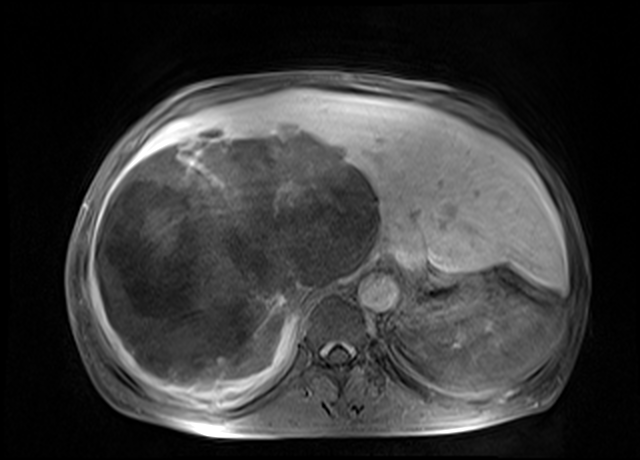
Preoperative liver MRI, hepatobiliary phase (gadoxetate), axial slice.
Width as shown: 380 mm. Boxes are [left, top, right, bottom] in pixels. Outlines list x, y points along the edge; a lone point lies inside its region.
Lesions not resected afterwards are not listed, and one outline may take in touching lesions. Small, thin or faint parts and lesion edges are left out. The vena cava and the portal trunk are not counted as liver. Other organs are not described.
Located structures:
- Liver: [88, 88, 569, 403]
- Spleen: [398, 300, 565, 391]
- Lesion: [94, 122, 381, 393]; 180 mm across on this slice; darker than the surrounding parenchyma